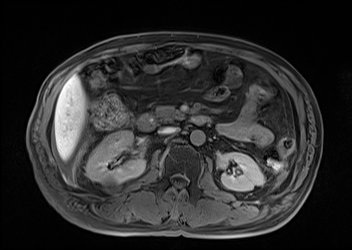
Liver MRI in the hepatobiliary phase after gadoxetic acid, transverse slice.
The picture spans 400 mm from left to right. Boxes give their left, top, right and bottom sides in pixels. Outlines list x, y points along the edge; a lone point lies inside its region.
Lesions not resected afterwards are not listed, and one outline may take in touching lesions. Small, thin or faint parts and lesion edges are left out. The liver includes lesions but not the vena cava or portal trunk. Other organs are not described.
The liver is seen at outline (73, 76) (78, 79) (84, 96) (84, 115) (76, 142) (70, 154) (66, 158) (63, 158) (59, 153) (56, 143) (55, 111) (62, 89). The right paraspinal muscle group (erector spinae) lies at outline (141, 191) (152, 193) (156, 200) (163, 196) (168, 197) (169, 210) (158, 223) (150, 223) (134, 218) (116, 222) (106, 219) (98, 213) (98, 209) (102, 205) (121, 200). The left paraspinal muscle group (erector spinae) is seen at outline (200, 199) (220, 202) (231, 208) (233, 208) (235, 205) (251, 206) (256, 209) (256, 214) (251, 219) (239, 223) (220, 221) (190, 227) (180, 218) (178, 211) (179, 205) (182, 202) (187, 202) (193, 206).